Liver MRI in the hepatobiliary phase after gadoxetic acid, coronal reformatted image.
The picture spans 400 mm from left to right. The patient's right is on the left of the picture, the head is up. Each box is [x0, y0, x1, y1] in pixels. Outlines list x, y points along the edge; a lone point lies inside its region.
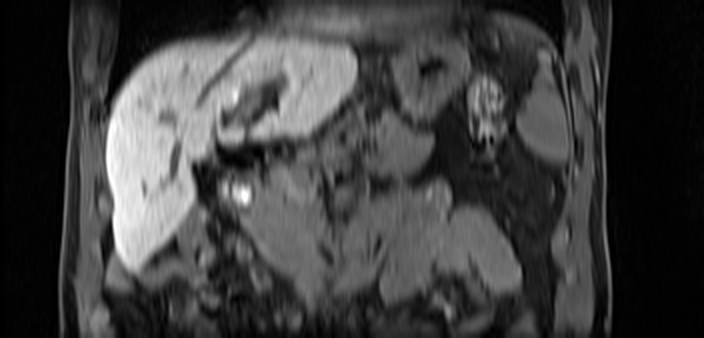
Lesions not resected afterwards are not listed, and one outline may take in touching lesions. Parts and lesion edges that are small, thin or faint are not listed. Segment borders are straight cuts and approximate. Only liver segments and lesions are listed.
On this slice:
- S2: outline 289,37 306,37 309,42 346,42 355,54 357,72 351,93 339,101 330,115 278,115 278,96 286,88 290,70 296,67
- S3: outline 263,116 326,116 327,120 321,120 314,131 305,131 302,136 253,136 250,128 256,127
- S4: outline 254,37 278,37 281,42 288,42 295,67 289,70 285,83 255,83 232,110 222,110 217,121 222,96 216,91 223,79 234,77 238,64 248,56 244,43 252,42 and outline 223,127 242,127 245,133 243,141 242,142 221,142 218,133 222,130
- S5: outline 111,116 214,116 217,122 213,151 209,157 195,163 191,170 195,204 187,220 169,233 157,252 149,254 144,268 125,268 114,246 114,202 106,167 106,133
- S8: outline 217,37 253,37 253,40 243,43 247,56 237,64 233,77 223,78 215,91 221,96 221,109 216,116 112,115 122,85 149,53 158,53 160,48 176,48 179,42 214,42